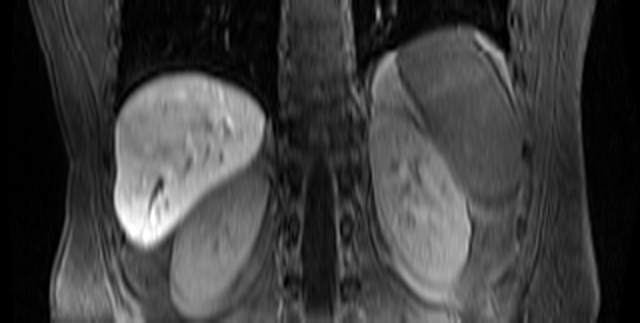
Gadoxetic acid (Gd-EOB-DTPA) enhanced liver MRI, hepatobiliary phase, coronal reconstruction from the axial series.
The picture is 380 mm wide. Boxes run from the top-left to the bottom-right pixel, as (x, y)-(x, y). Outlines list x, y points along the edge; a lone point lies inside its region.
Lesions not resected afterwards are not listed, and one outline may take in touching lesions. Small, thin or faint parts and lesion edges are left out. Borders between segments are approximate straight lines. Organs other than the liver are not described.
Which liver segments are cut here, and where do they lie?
Segment VI lies at (114, 112)-(263, 245). Segment VII is seen at (124, 72)-(259, 112).
This slice passes through no resected lesion.